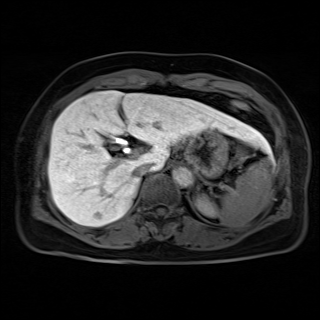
Gd-EOB-DTPA MRI, hepatobiliary phase, before liver resection, transverse slice.
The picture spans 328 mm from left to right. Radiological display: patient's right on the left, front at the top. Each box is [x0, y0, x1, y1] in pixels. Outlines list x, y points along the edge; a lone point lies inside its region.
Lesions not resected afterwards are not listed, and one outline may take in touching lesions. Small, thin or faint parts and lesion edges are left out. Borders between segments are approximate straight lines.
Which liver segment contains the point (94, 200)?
Segment 6.
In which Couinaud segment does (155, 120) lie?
Segment 3.
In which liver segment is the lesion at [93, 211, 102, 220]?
Segment 6.
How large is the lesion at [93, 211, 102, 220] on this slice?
About 11 mm.
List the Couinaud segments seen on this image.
Segments 1, 3, 4, 5 and 6.
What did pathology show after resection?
Hepatocellular carcinoma.